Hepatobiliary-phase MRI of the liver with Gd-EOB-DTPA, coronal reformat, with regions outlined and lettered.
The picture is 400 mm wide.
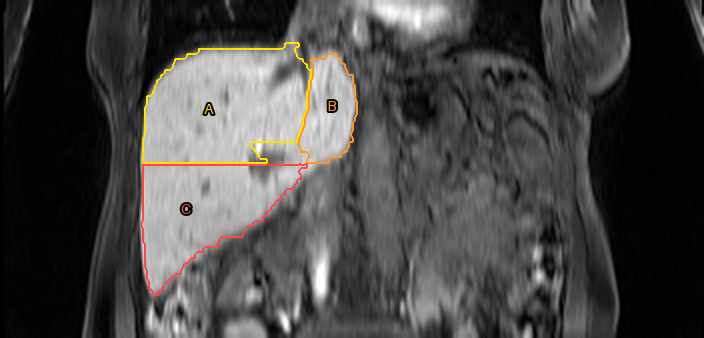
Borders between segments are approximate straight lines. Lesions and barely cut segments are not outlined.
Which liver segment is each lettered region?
A: segment VIII
B: segment I
C: segment V